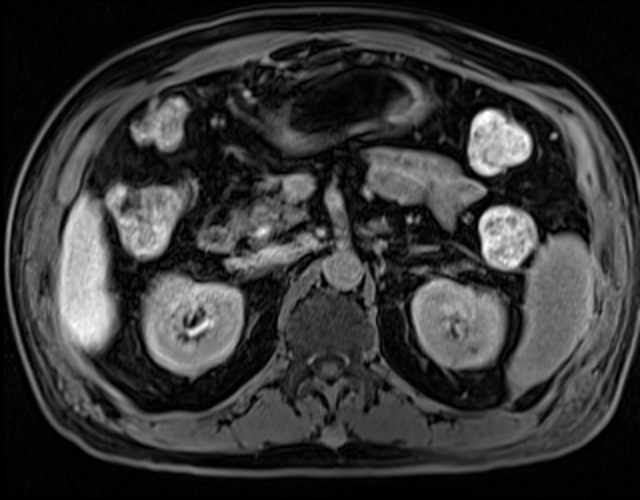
Gadoxetic acid (Gd-EOB-DTPA) enhanced liver MRI, hepatobiliary phase, transverse slice.
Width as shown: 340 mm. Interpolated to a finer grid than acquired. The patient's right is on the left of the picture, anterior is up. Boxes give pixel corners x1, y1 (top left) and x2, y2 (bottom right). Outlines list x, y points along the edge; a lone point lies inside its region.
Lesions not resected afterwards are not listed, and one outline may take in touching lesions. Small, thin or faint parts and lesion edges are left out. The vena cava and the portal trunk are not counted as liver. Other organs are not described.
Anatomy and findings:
- Liver: x1=58 y1=196 x2=119 y2=353
- Spleen: x1=510 y1=238 x2=587 y2=391
- Right paraspinal musculature: outline 264,392 277,392 292,410 296,409 298,400 311,394 323,406 323,419 307,435 287,441 266,439 259,445 236,443 210,447 154,435 154,428 170,422 211,422 225,426 245,414
- Left paraspinal musculature: outline 358,392 363,392 366,412 380,403 380,394 391,392 423,414 430,426 507,418 513,429 487,441 370,439 358,435 340,417 342,400
No resected lesion lies on this slice.